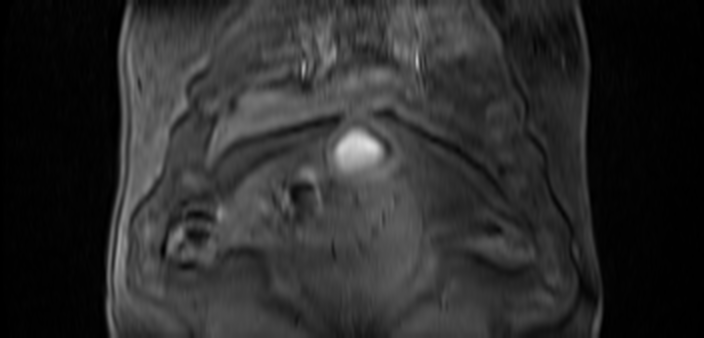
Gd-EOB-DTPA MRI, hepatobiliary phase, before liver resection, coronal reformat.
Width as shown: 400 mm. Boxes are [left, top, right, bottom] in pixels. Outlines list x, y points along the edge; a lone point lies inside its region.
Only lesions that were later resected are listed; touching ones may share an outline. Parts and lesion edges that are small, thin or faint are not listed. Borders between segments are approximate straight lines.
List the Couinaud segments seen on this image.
Segment 3.
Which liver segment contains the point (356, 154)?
Segment 3.